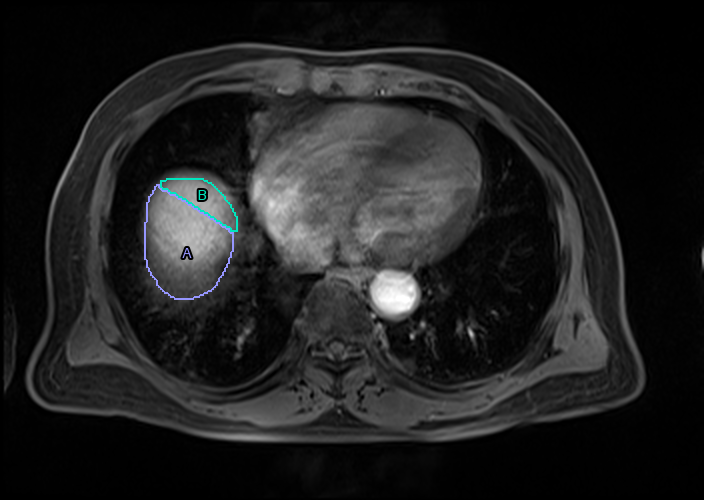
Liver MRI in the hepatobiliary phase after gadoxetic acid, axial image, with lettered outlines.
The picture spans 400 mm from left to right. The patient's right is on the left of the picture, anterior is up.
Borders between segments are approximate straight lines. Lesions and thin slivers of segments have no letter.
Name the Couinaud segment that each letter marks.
A: segment VIII
B: segment IV